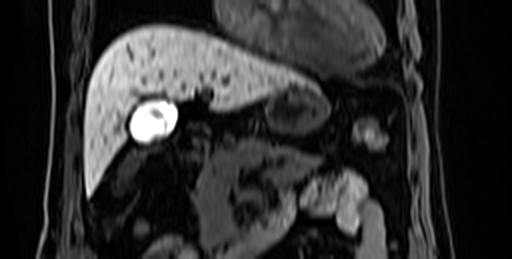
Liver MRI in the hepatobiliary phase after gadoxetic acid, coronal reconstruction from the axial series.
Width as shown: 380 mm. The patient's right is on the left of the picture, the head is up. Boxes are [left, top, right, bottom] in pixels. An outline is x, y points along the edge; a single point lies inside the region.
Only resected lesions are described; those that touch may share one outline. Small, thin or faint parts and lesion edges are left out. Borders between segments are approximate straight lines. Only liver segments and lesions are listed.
S2 is seen at [210, 37, 317, 88]. S3 occupies [212, 89, 279, 112]. S4 occupies [158, 24, 213, 100]. S5: [84, 105, 129, 193]. S8 occupies [86, 24, 161, 105].